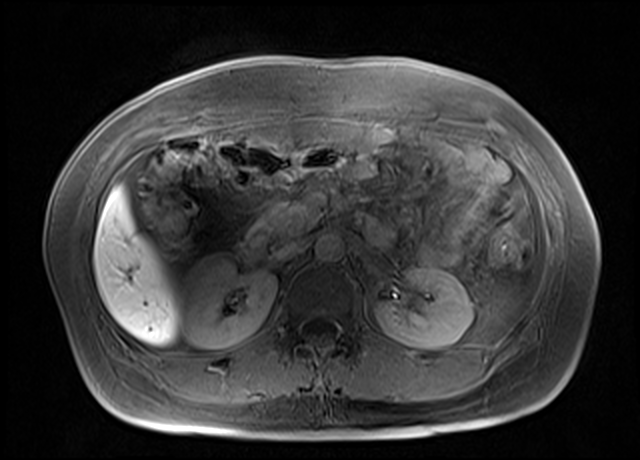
Gadoxetic acid (Gd-EOB-DTPA) enhanced liver MRI, hepatobiliary phase, axial image.
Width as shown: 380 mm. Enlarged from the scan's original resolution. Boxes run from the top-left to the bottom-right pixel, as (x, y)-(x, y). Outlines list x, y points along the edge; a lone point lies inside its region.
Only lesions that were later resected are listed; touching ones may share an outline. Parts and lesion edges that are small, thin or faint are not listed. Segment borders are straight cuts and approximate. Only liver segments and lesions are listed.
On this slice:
- Segment V (right anterior section, inferior): outline (116, 190) (123, 194) (133, 233) (147, 244) (155, 261) (125, 267) (96, 267) (94, 248) (100, 218)
- Segment VI (right posterior section, inferior): outline (148, 262) (157, 262) (175, 308) (173, 335) (163, 343) (146, 341) (128, 331) (108, 309) (98, 285) (96, 268) (125, 268)
No resected lesion lies on this slice.